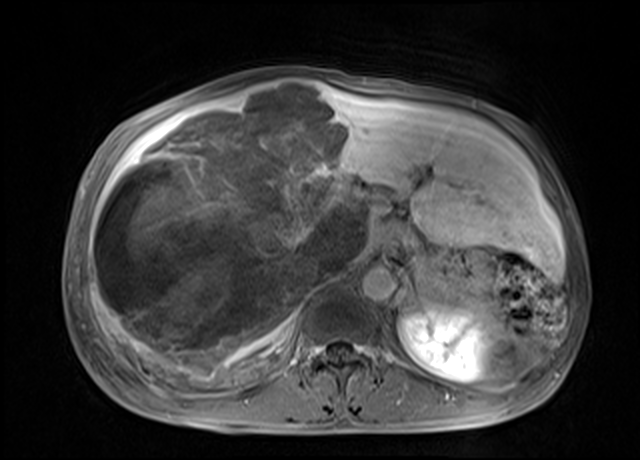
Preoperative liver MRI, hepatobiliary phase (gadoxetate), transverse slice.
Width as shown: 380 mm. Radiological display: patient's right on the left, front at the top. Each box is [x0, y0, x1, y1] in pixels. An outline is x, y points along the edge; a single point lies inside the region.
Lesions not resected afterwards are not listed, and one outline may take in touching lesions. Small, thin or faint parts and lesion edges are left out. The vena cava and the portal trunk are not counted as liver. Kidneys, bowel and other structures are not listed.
{"liver": "outline 280,78 315,78 368,98 435,104 499,128 529,158 555,208 563,283 479,241 430,237 412,221 408,197 389,217 409,224 425,249 374,247 349,275 316,291 293,327 209,379 122,349 86,291 86,228 114,162 154,124", "spleen": "outline 498,340 513,340 520,354 525,354 532,342 541,342 549,351 515,383 494,385 484,375 484,354", "liver lesion": "outline 280,82 317,86 333,108 329,123 349,128 339,167 371,186 367,249 269,335 198,379 152,355 100,301 96,218 124,168 182,118 243,108 250,92; measuring 188 mm on this slice; hypointense to the surrounding liver"}